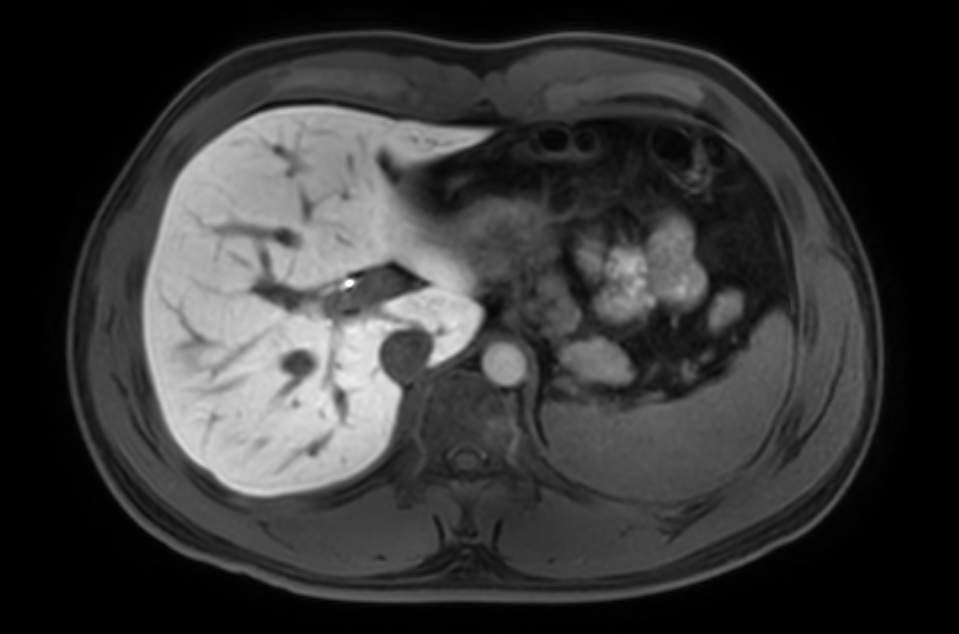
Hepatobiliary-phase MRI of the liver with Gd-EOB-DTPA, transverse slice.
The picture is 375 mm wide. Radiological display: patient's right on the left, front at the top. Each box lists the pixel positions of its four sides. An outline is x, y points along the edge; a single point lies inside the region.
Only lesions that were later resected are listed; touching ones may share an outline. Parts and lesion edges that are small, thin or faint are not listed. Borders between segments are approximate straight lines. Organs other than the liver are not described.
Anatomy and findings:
- Couinaud segment I: outline (425, 285) (467, 294) (481, 308) (481, 323) (472, 339) (442, 362) (429, 357) (432, 338) (424, 330) (407, 327) (386, 332) (381, 323) (381, 310) (388, 301)
- Couinaud segment III: outline (384, 118) (417, 120) (418, 123) (445, 127) (479, 127) (488, 133) (486, 138) (470, 147) (412, 165) (400, 165) (384, 149) (384, 125) (381, 124) and outline (397, 196) (408, 205) (412, 218) (428, 241) (463, 269) (470, 283) (470, 291) (461, 293) (440, 284) (429, 284) (400, 259)
- Couinaud segment IV: outline (288, 107) (337, 107) (383, 118) (385, 151) (378, 165) (396, 196) (401, 261) (372, 263) (338, 277) (203, 151) (242, 120)
- Couinaud segment VII: outline (155, 356) (280, 358) (283, 363) (376, 356) (380, 371) (399, 388) (399, 401) (385, 446) (353, 474) (303, 490) (244, 492) (194, 460) (173, 435) (155, 385) (151, 366)
- Couinaud segment VIII: outline (201, 152) (339, 278) (314, 295) (269, 284) (262, 290) (266, 298) (285, 310) (296, 310) (312, 299) (338, 324) (356, 317) (380, 317) (385, 337) (378, 355) (148, 355) (144, 294) (162, 216) (173, 184)